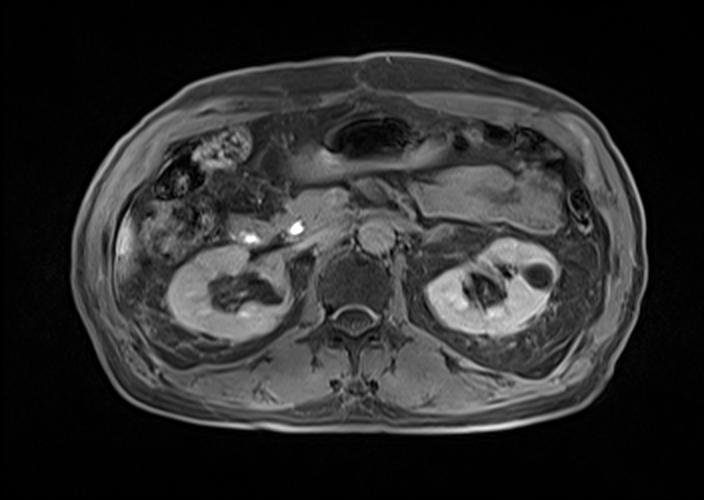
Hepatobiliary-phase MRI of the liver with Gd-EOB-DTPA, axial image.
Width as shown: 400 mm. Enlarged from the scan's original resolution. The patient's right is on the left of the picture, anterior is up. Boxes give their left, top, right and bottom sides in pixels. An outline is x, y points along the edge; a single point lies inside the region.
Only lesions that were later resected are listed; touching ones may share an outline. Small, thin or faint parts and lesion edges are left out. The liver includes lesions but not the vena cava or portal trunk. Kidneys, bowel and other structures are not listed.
Liver: left=116, top=216, right=131, bottom=261. Right paraspinal muscle group: left=200, top=346, right=349, bottom=407. The left paraspinal muscle group lies at left=362, top=348, right=497, bottom=411.